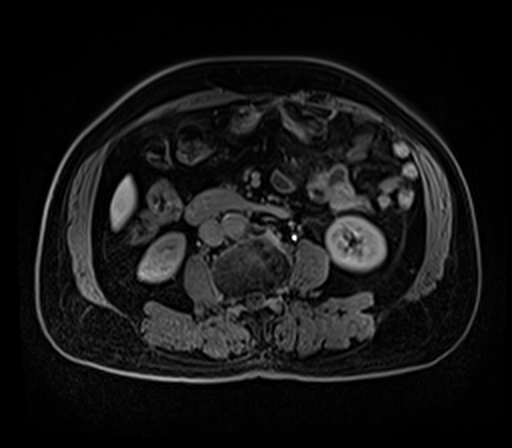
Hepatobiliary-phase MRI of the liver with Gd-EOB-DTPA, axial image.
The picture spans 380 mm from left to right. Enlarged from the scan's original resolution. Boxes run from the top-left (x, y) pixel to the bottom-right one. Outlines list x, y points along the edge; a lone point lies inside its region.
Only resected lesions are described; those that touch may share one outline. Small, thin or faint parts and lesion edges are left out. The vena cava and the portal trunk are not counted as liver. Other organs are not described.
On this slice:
- Liver: outline 124,178 129,178 131,180 131,185 133,186 133,205 131,206 129,213 125,216 125,219 119,225 114,225 112,223 112,198 114,197 120,182
- Right paraspinal musculature: outline 216,316 231,316 240,328 247,328 251,334 251,347 239,353 232,351 229,357 210,357 197,347 166,351 158,349 148,341 140,329 140,326 144,325 144,320 207,320
- Left paraspinal musculature: outline 294,302 307,302 308,306 317,308 320,312 338,316 371,314 373,335 352,339 349,347 316,347 311,351 286,349 274,341 274,332 278,318 285,316 288,306
No resected lesion lies on this slice.